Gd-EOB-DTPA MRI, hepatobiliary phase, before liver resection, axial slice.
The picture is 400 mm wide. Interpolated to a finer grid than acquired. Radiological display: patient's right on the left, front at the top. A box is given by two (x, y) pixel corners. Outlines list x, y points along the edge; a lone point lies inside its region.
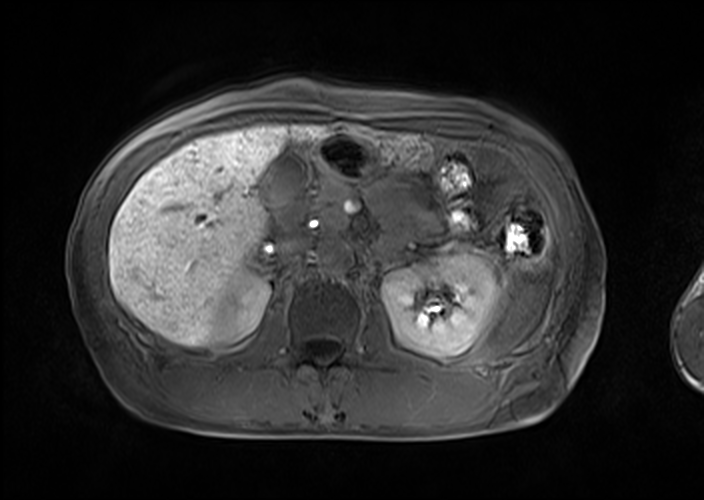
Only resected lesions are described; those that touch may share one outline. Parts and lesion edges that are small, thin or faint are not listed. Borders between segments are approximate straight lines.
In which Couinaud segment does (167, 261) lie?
Segment VI.
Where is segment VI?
(108, 188)-(261, 345).
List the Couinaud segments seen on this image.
Segments IV, V and VI.
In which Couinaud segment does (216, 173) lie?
Segment V.